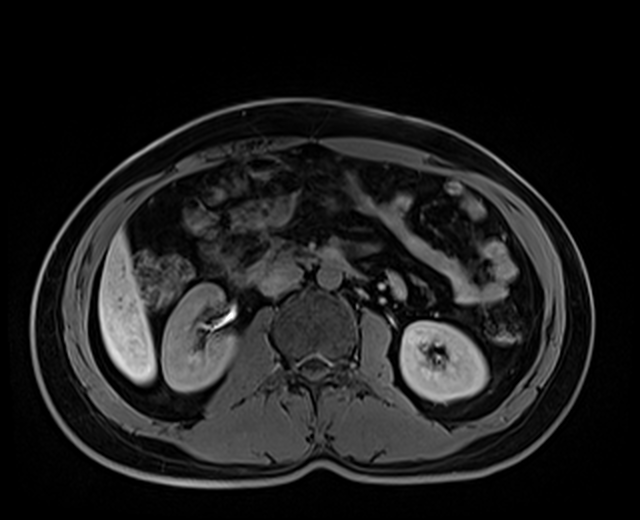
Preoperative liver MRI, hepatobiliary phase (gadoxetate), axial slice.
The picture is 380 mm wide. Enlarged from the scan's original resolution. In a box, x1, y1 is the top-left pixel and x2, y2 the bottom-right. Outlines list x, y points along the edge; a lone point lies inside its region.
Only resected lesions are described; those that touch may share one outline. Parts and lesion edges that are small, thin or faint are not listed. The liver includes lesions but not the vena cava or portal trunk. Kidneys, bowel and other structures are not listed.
The liver is seen at x1=100 y1=232 x2=155 y2=381. The right paraspinal muscle group (erector spinae) lies at x1=184 y1=396 x2=309 y2=461. The left paraspinal muscle group (erector spinae) occupies x1=322 y1=392 x2=457 y2=463.